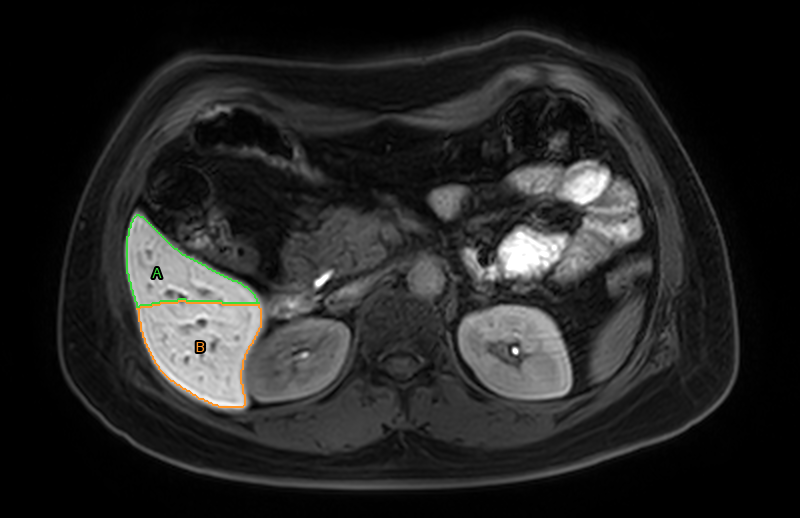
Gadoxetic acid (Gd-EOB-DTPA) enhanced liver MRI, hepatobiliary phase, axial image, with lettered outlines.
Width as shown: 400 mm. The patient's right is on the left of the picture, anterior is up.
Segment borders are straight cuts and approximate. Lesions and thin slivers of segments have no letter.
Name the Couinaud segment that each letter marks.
A: segment V (right anterior section, inferior)
B: segment VI (right posterior section, inferior)